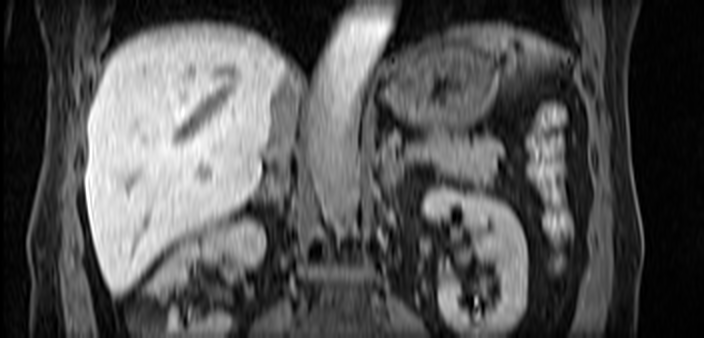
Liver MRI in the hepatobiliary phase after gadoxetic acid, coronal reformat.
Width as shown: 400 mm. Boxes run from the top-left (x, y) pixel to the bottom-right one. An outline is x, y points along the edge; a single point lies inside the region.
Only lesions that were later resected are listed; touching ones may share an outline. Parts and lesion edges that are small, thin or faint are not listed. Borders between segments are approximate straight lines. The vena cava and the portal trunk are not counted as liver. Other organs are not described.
The liver lies at outline 175,21 218,21 220,26 236,26 239,32 254,32 281,59 281,77 269,107 269,130 259,154 261,172 240,205 224,216 181,231 159,249 127,289 113,295 100,267 88,215 90,112 118,48 149,26 173,26.